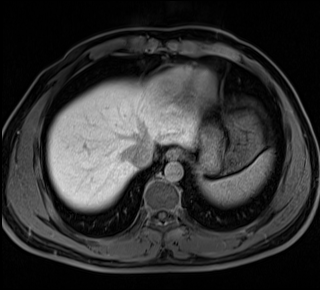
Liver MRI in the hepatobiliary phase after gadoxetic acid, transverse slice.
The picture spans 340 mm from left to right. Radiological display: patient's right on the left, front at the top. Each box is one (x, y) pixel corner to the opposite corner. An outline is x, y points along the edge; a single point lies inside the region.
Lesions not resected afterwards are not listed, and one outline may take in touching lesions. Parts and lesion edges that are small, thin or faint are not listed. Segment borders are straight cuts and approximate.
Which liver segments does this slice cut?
Segments II, IV, VII and VIII.
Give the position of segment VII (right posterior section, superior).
Outline 125,157 135,168 135,170 110,201 96,208 78,207 68,202 59,192 50,168 55,166.
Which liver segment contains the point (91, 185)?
Segment VII (right posterior section, superior).
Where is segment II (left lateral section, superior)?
Outline 147,87 152,87 167,104 195,115 195,133 189,144 179,142 161,143 157,141 151,143 145,95 145,89.
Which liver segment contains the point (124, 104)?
Segment IV (left medial section).